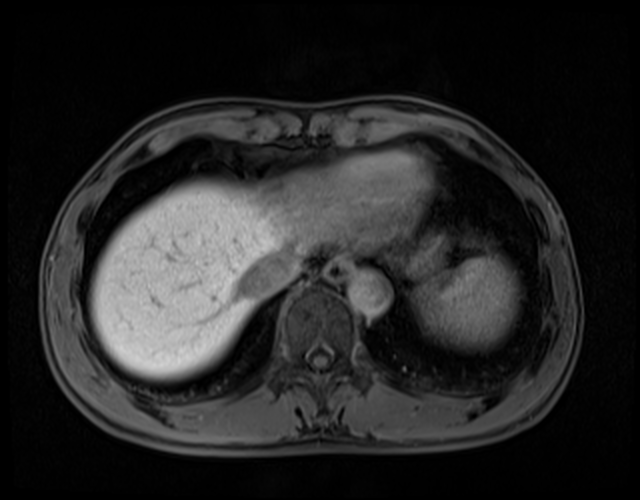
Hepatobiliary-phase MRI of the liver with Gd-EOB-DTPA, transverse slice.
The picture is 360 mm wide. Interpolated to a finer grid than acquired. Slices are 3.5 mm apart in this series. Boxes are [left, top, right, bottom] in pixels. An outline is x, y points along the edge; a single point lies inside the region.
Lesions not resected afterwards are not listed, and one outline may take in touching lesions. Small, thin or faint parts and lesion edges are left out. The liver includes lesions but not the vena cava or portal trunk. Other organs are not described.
The liver occupies [90, 186, 281, 377]. The spleen lies at [424, 258, 513, 341].
This slice passes through no resected lesion.